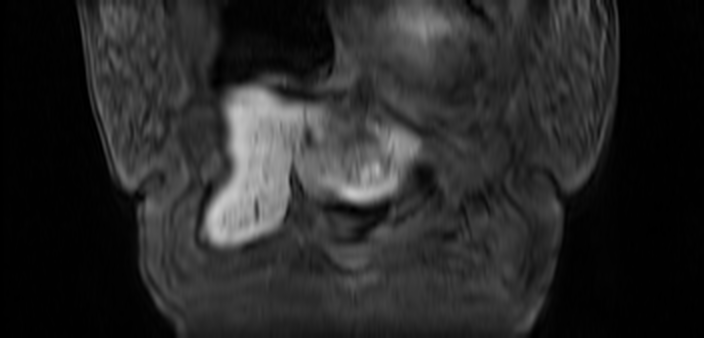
Hepatobiliary-phase MRI of the liver with Gd-EOB-DTPA, coronal reconstruction from the axial series.
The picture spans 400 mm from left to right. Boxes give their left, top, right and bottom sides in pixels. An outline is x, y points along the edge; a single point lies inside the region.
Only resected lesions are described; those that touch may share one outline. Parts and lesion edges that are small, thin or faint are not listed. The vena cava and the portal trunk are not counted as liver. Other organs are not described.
The liver occupies outline (238, 85) (265, 85) (287, 106) (336, 111) (337, 120) (349, 127) (396, 121) (419, 138) (419, 151) (399, 175) (393, 194) (380, 200) (335, 200) (330, 189) (305, 184) (291, 173) (281, 225) (234, 247) (219, 247) (208, 241) (202, 223) (210, 202) (232, 178) (222, 101).